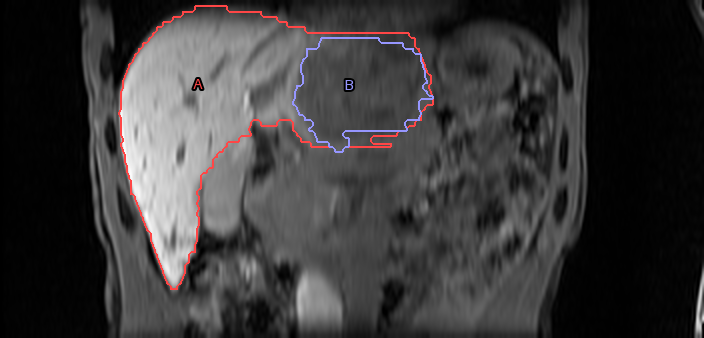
Gadoxetic acid (Gd-EOB-DTPA) enhanced liver MRI, hepatobiliary phase, coronal reconstruction from the axial series, with lettered outlines.
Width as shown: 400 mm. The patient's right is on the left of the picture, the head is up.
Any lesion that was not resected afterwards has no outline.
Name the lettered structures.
A: liver
B: hepatic lesion (later resected)